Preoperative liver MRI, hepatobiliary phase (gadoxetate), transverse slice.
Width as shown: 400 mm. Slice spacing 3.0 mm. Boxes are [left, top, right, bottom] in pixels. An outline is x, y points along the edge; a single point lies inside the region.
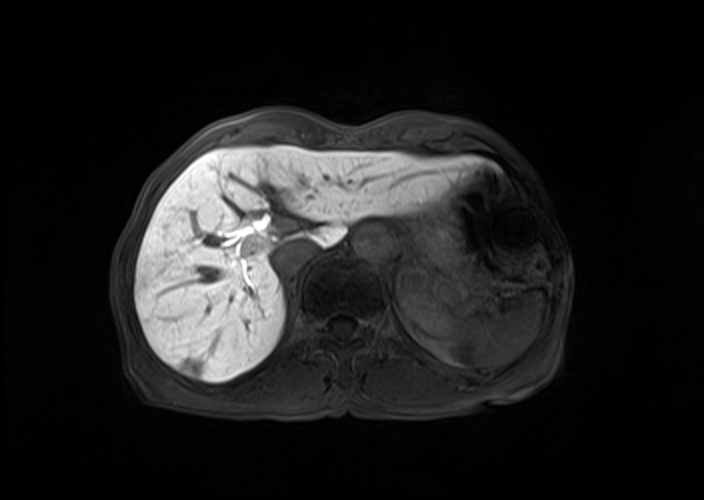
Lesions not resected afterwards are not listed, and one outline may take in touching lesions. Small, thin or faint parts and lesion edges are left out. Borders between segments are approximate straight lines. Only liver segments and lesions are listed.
Segment I (caudate lobe): outline 330,222 341,222 347,226 347,233 339,240 339,243 333,247 326,247 325,249 322,249 309,237 290,237 290,234 309,232 316,226 329,224. Segment III (left lateral section, inferior): outline 266,146 401,150 422,156 479,154 491,158 503,173 486,173 453,195 407,215 372,217 351,225 341,221 322,223 296,215 284,205 278,188 266,171. Segment IV (left medial section) lies at outline 218,148 263,148 265,171 271,180 259,184 259,193 269,204 269,221 265,225 178,181 178,176 194,160. Segment VII (right posterior section, superior) lies at outline 264,268 273,268 277,274 283,290 285,321 277,345 253,369 219,383 208,383 172,369 148,345 134,303 134,288 205,280 210,276. Segment VIII (right anterior section, superior) occupies outline 172,180 263,224 273,238 273,267 134,287 138,250 148,218. Lesion: outline 184,358 191,358 192,360 199,360 201,362 201,371 197,374 197,377 182,371 182,360, lying in segment VII, measuring 13 mm on this slice, hypointense to the surrounding liver.